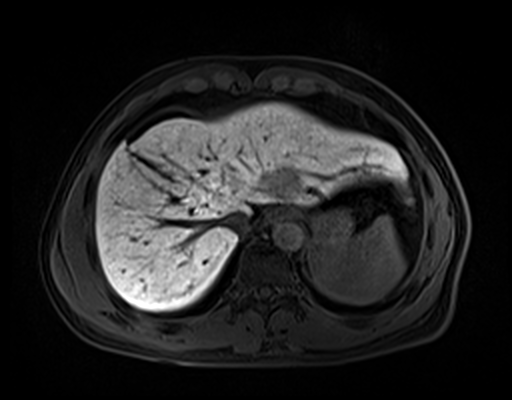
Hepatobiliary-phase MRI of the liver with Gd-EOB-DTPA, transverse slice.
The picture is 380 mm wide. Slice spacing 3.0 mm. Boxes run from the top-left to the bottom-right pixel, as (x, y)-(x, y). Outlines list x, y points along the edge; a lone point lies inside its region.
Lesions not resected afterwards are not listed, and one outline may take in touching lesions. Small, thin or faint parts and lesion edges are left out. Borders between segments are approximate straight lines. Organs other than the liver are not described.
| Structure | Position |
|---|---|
| segment II | (283, 155) |
| segment IV | (199, 154) |
| segment VII | (173, 270) |
| segment VIII | (135, 203) |
| hepatic lesion | (260, 166)-(301, 195); located in segment II; measuring 32 mm on this slice; hypointense relative to the liver |